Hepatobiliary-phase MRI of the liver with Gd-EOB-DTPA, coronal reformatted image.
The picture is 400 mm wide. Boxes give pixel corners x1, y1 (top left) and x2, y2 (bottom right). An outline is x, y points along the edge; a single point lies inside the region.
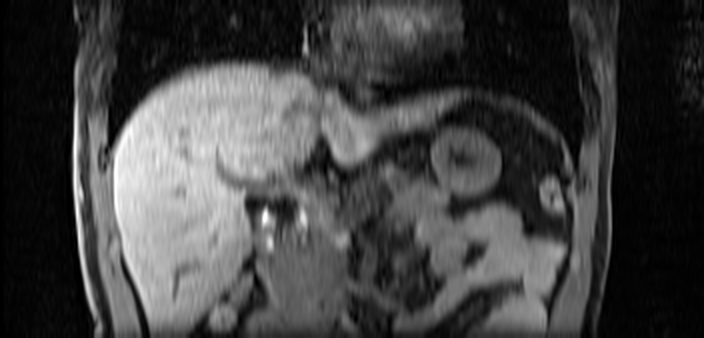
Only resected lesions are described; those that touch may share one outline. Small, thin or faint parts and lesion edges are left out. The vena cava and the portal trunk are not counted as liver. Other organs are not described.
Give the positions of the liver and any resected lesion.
The liver lies at outline 205,63 294,69 307,75 321,100 336,95 357,116 429,95 453,98 426,126 381,131 358,163 339,163 319,136 307,157 285,157 260,179 230,179 243,191 249,252 187,337 150,337 114,209 116,149 143,100.
This slice passes through no resected lesion.